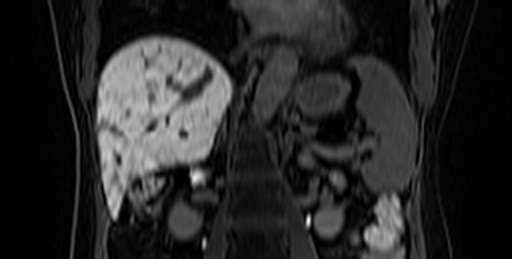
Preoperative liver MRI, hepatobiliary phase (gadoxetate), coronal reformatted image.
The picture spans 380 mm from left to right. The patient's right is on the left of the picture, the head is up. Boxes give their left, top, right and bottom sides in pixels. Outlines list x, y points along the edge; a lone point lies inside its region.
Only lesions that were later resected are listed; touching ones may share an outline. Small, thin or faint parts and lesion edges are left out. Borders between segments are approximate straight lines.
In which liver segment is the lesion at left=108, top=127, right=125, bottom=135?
S5.
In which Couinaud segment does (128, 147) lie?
S5.
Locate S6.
Outline (186, 119) (216, 119) (217, 126) (213, 132) (213, 138) (203, 139) (202, 132) (199, 131) (192, 122) (186, 122).
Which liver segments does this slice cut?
S5, S6, S7 and S8.